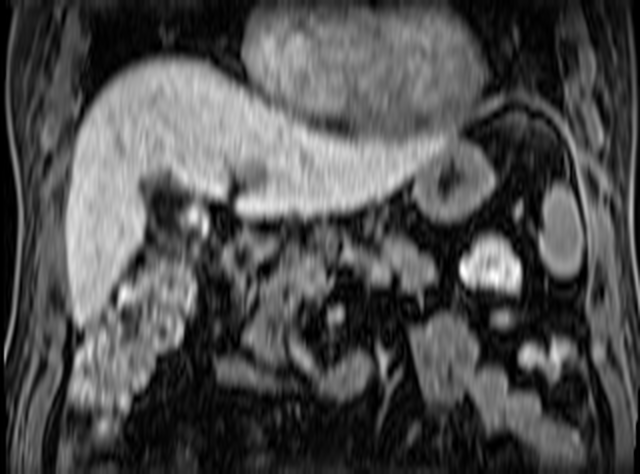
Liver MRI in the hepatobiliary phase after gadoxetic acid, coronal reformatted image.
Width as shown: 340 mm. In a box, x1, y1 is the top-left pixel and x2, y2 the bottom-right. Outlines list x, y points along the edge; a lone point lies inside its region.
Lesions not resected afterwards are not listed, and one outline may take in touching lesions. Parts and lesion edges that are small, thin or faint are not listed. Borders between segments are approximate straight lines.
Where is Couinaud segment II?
Outline 282,119 302,119 311,132 322,132 325,138 362,138 365,145 400,145 403,138 430,138 433,132 452,132 453,136 447,139 439,156 429,157 418,171 265,171 262,166 276,149.
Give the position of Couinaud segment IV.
Outline 169,59 200,59 247,99 256,99 267,112 277,113 279,136 261,166 264,177 229,177 226,196 199,196 178,177 168,176 172,169.
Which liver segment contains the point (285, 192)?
Couinaud segment III.
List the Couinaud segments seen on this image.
Couinaud segments II, III, IV, V and VIII.
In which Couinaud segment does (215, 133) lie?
Couinaud segment IV.
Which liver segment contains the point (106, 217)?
Couinaud segment V.